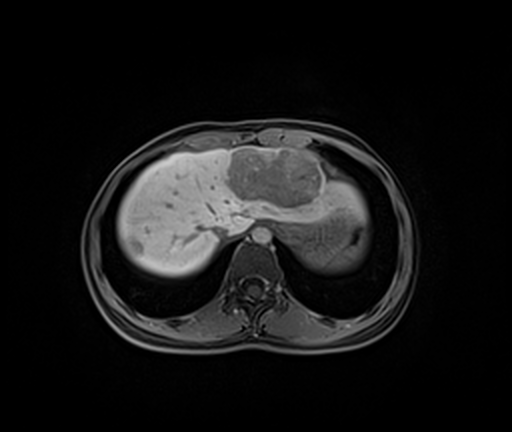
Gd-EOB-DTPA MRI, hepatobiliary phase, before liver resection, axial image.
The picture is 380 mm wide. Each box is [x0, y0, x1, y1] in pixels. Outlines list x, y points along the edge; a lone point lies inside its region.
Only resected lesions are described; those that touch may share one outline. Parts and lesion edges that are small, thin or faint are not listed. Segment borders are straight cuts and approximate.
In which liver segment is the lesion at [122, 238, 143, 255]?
Segment VII.
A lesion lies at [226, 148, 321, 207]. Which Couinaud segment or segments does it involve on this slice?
Segment II with extension into segment IV.
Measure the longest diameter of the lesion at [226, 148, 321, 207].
About 72 mm.
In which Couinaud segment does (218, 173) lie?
Segment IV (left medial section).
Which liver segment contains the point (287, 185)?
Segment II (left lateral section, superior).
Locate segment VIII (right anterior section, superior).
Outline 174,154 219,218 219,225 161,231 120,231 118,216 128,190 146,168.
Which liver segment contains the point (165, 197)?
Segment VIII (right anterior section, superior).
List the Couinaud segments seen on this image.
Segments I, II, IV, VII and VIII.